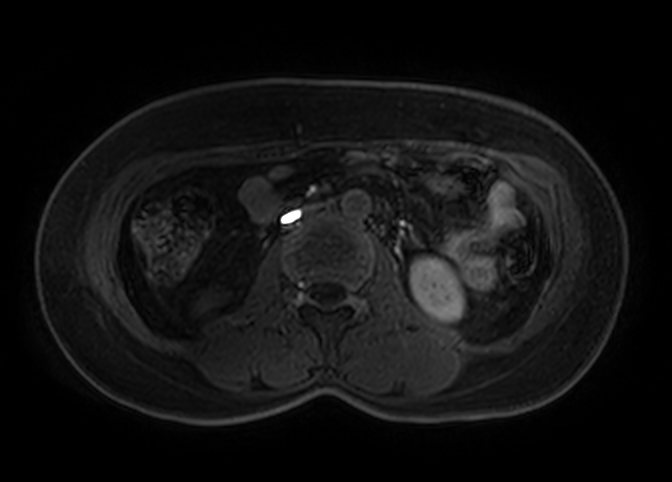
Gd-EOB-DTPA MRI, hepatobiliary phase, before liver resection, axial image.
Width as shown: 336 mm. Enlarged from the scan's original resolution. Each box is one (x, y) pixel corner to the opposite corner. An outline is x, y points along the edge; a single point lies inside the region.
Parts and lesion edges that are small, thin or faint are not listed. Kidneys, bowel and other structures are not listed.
{"right paraspinal muscle group (erector spinae)": "outline 258,320 269,320 278,332 295,332 302,324 317,332 323,357 319,365 309,366 303,383 270,385 254,371 245,391 232,393 202,375 194,363 196,350 201,354 226,330 245,330", "left paraspinal muscle group (erector spinae)": "outline 356,328 364,344 375,344 402,332 437,332 459,352 455,375 445,389 421,397 404,393 403,379 398,379 395,387 385,393 362,391 352,385 342,361 342,350 338,349 338,340"}